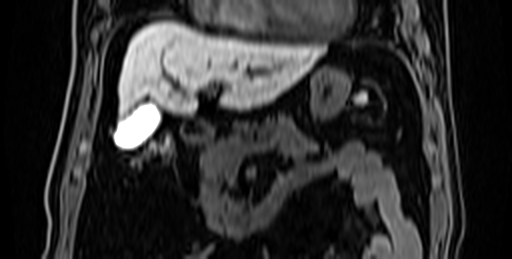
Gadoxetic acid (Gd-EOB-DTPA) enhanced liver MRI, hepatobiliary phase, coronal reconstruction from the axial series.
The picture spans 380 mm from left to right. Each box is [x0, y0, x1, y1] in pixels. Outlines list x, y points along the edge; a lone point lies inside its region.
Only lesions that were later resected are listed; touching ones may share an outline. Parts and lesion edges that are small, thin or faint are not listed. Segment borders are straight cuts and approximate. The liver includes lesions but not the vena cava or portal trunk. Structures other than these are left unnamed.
The liver lies at outline 157,20 182,20 202,36 228,36 243,45 327,45 327,51 271,104 259,104 247,112 222,108 218,98 226,86 213,80 197,90 199,108 195,112 168,112 160,104 152,104 154,96 143,96 143,104 118,116 116,98 126,49 145,24.